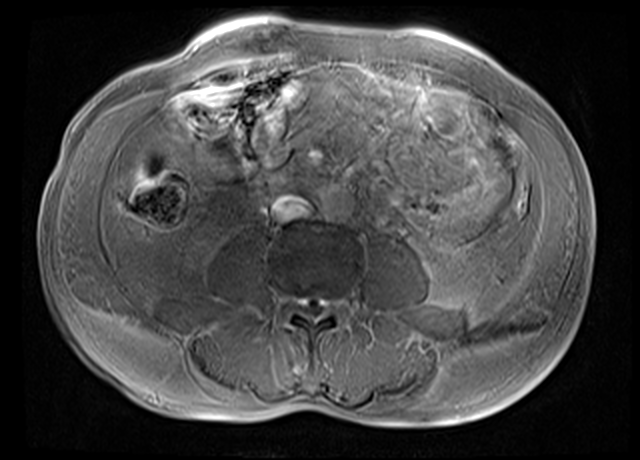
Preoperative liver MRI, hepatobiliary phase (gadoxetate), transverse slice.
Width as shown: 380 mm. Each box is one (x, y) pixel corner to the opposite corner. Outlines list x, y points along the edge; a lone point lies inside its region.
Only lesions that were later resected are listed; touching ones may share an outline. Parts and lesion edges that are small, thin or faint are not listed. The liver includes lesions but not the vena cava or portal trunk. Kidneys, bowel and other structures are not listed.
The liver is seen at (142, 150) to (165, 179).
This slice passes through no resected lesion.